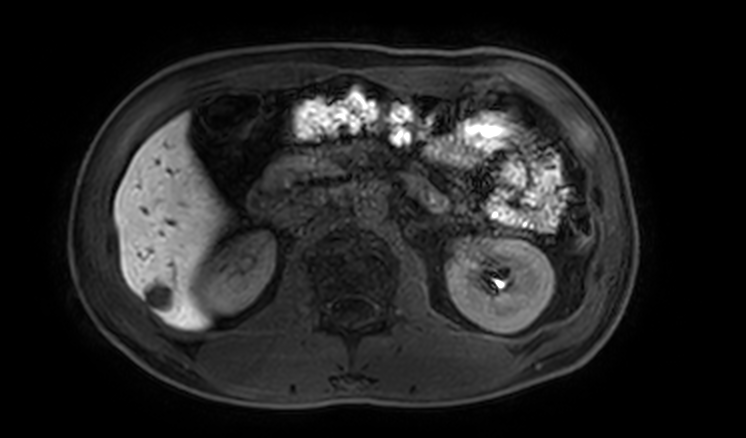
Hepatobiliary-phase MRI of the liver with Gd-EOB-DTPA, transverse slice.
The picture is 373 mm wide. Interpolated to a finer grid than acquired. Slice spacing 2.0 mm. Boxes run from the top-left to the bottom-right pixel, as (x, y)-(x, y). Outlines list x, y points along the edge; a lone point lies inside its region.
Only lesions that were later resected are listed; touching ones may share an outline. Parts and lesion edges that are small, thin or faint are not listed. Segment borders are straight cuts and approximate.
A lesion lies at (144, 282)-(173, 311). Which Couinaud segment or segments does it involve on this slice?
S6.
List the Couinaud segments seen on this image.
S5 and S6.
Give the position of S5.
(114, 122)-(223, 265).
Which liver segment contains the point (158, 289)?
S6.
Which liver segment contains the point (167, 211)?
S5.